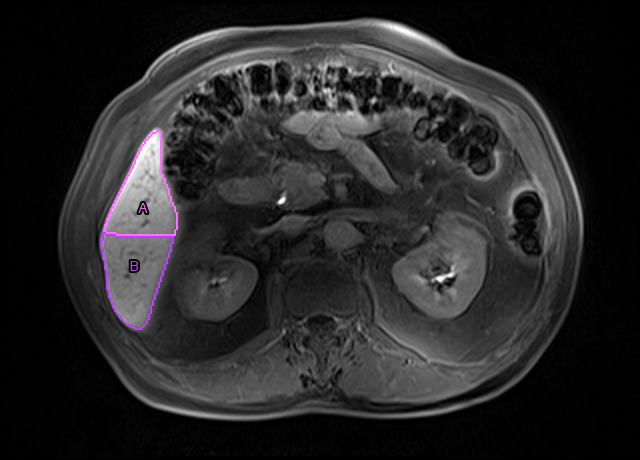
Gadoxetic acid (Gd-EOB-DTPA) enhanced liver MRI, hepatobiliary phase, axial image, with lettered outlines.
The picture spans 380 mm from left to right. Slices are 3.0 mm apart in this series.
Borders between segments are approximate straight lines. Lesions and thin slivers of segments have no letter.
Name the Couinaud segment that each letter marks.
A: segment V
B: segment VI